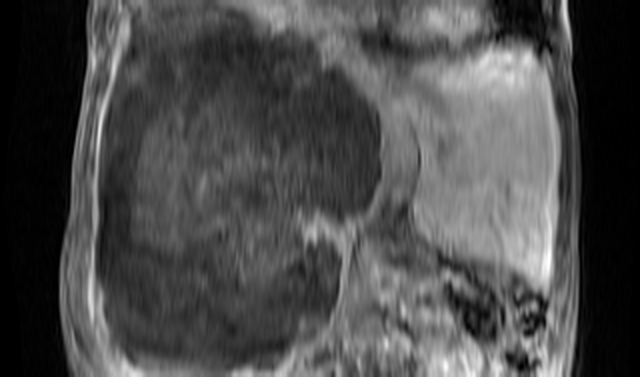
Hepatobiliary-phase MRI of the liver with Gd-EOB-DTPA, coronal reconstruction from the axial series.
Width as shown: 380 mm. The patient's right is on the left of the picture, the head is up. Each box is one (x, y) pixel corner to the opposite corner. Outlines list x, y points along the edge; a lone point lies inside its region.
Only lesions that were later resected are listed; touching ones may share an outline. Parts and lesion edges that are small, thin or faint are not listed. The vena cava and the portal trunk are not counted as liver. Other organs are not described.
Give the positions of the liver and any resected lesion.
Liver: (86, 0) to (563, 376). The lesion occupies (90, 0) to (409, 376), 246 mm across on this slice, hypointense relative to the liver.